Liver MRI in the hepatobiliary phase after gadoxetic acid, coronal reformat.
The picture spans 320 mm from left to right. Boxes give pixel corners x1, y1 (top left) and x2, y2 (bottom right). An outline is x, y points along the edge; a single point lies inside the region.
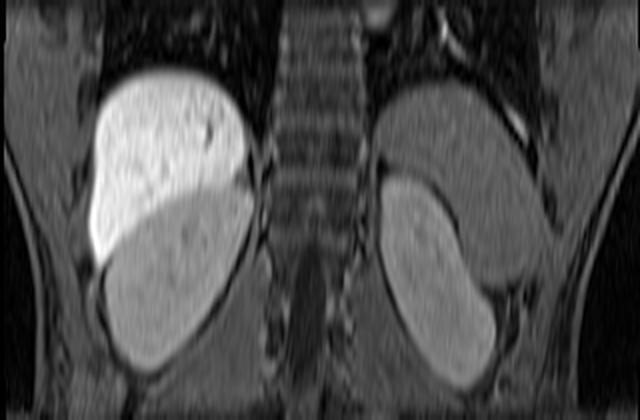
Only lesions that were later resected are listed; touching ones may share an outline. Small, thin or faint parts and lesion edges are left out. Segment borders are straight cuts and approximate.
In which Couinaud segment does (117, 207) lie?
Segment 6.
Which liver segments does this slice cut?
Segments 6 and 7.